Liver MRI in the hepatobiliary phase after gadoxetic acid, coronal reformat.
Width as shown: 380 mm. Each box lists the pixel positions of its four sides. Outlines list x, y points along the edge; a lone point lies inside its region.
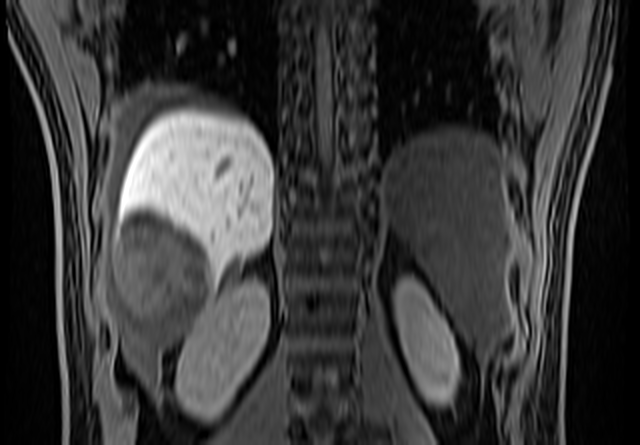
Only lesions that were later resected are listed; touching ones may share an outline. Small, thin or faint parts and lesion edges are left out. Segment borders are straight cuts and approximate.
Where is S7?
Outline (169, 111) (210, 111) (213, 116) (236, 116) (238, 121) (248, 121) (261, 137) (271, 163) (271, 201) (122, 201) (124, 183) (136, 147) (148, 127).
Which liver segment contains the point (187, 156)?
S7.
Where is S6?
Outline (122, 202) (271, 202) (271, 226) (267, 241) (256, 252) (231, 257) (225, 264) (215, 284) (213, 307) (196, 318) (186, 318) (184, 323) (131, 323) (130, 309) (122, 307) (118, 289) (112, 286) (112, 244).
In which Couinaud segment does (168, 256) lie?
S6.
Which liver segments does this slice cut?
S6 and S7.
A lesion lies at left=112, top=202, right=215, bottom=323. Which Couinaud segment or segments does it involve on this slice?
S6.